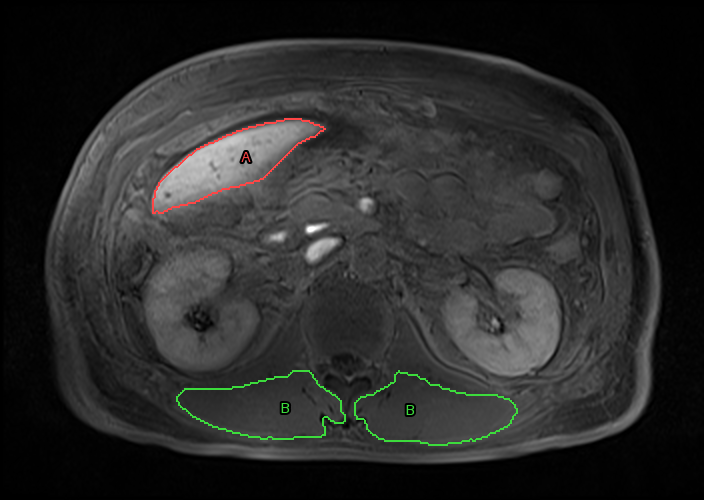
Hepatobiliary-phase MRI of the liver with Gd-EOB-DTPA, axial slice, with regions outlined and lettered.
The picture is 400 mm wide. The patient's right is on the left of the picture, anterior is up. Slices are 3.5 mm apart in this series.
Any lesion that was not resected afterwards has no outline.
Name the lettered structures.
A: liver
B: back muscle group (paraspinal)